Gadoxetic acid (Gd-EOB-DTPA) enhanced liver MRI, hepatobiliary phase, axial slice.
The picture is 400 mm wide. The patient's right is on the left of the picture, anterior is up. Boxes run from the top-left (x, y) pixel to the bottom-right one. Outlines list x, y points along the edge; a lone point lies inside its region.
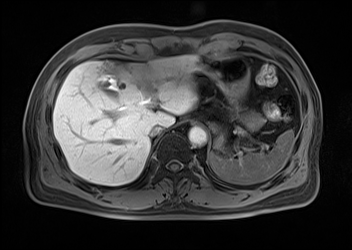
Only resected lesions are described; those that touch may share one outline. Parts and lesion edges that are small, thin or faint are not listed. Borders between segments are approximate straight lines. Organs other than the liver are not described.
{"segment I": "(159, 118)", "segment II": "(175, 90)", "segment IV": "(130, 84)", "segment VII": "(113, 162)", "segment VIII": "(81, 113)"}